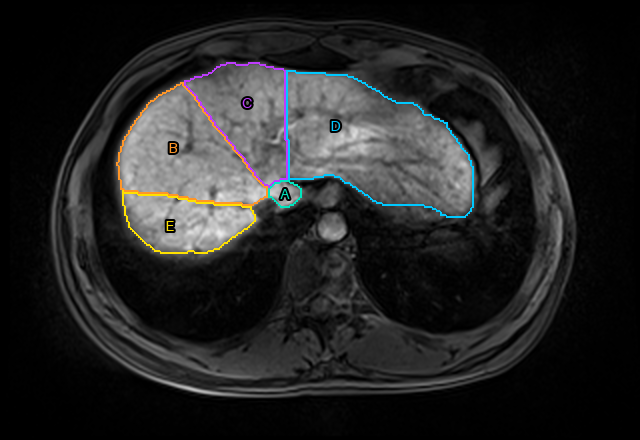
Hepatobiliary-phase MRI of the liver with Gd-EOB-DTPA, transverse slice, with regions outlined and lettered.
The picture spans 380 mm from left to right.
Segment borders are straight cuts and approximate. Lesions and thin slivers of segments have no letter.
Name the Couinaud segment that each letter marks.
A: segment I (caudate lobe)
B: segment VIII (right anterior section, superior)
C: segment IV (left medial section)
D: segment II (left lateral section, superior)
E: segment VII (right posterior section, superior)